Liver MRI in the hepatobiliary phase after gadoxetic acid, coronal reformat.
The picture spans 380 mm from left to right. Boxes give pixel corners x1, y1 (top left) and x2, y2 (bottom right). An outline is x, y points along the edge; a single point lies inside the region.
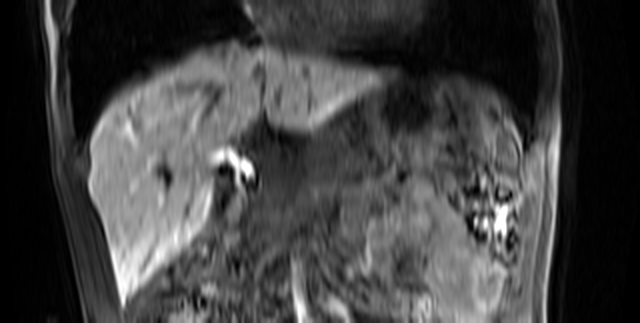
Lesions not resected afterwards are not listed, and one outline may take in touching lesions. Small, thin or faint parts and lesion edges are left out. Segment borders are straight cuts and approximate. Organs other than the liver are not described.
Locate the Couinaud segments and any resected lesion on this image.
Segment II (left lateral section, superior) is seen at x1=260 y1=50 x2=381 y2=115. Segment III (left lateral section, inferior) lies at x1=270 y1=116 x2=327 y2=130. Segment IV (left medial section) occupies outline 221,45 240,45 242,50 261,51 261,109 254,120 235,130 219,150 206,150 218,94. Segment V (right anterior section, inferior) lies at x1=88 y1=166 x2=215 y2=297. Segment VIII (right anterior section, superior) is seen at x1=90 y1=45 x2=219 y2=166.
No lesion that was later resected is cut by this slice.